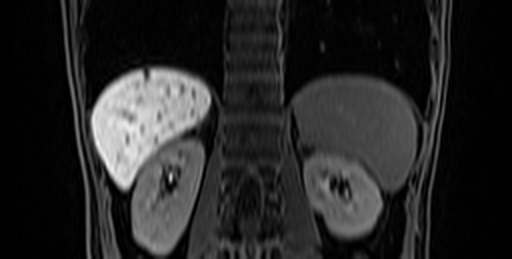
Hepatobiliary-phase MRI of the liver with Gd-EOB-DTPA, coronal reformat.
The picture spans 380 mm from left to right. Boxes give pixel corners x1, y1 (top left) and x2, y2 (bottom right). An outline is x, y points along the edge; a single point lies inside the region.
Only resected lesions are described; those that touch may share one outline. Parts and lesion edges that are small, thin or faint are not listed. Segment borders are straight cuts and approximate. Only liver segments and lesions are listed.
{"segment VI": "(122, 139)", "segment VII": "(143, 90)"}